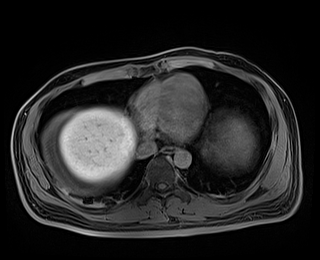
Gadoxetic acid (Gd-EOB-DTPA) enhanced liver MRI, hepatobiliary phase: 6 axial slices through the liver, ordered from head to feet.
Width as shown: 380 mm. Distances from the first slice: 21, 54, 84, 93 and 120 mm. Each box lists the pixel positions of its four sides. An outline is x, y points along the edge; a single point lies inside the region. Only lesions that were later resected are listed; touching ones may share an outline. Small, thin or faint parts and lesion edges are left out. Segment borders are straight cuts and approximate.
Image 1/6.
Shows Couinaud segments IV, VII and VIII.
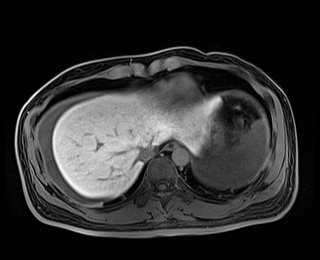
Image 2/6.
Shows Couinaud segments II, IV, VII and VIII.
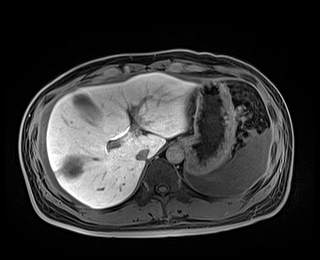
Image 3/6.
Shows Couinaud segments I, III, IV, VII and VIII. Lesion at left=55, top=153, right=91, bottom=182, located in Couinaud segment VII with extension into Couinaud segment VIII, measuring 48 mm on this slice, hypointense to the surrounding liver.
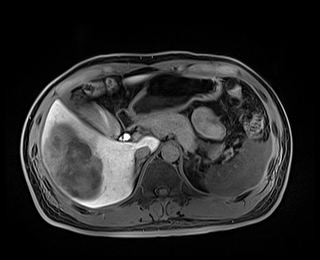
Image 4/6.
Shows Couinaud segments I, III, V and VI. Lesion at left=43, top=122, right=104, bottom=201, lying in Couinaud segments V and VI, measuring 103 mm on this slice, hypointense to the surrounding liver.
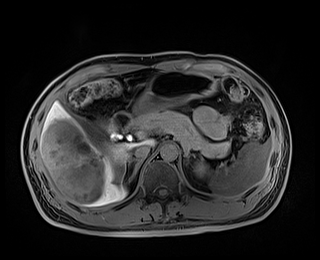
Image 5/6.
Shows Couinaud segments V and VI. Lesion at left=41, top=118, right=105, bottom=204, located in Couinaud segments V and VI, longest diameter 112 mm here, hypointense to the surrounding liver.
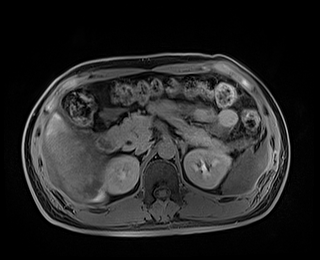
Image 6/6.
Shows Couinaud segments V and VI. Lesion at left=45, top=117, right=106, bottom=202, located in Couinaud segments V and VI, 109 mm across on this slice, hypointense relative to the liver.
Summary: lesion in Couinaud segments V and VI, up to 113 mm across; later resected. Pathology after resection: hepatocellular carcinoma. Pathology of the surrounding liver: fibrosis or cirrhosis.